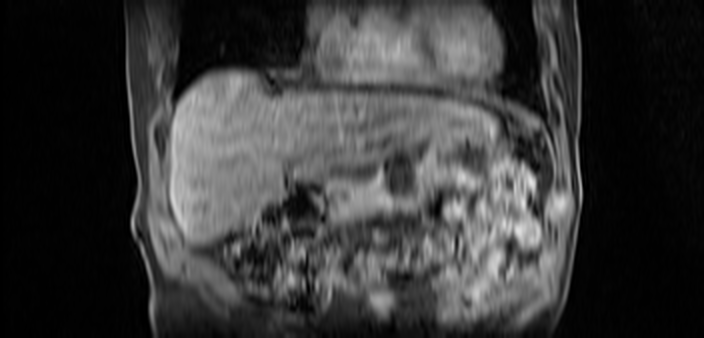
Gd-EOB-DTPA MRI, hepatobiliary phase, before liver resection, coronal reformat.
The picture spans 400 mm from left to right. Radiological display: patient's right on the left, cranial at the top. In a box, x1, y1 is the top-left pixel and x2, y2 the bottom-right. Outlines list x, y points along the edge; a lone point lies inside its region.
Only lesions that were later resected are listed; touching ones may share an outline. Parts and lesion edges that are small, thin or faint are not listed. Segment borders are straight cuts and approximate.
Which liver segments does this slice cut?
Segments II, III, IV and VIII.
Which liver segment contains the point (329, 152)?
Segment III.
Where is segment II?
x1=320 y1=95 x2=475 y2=137.
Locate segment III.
x1=296 y1=137 x2=417 y2=173.